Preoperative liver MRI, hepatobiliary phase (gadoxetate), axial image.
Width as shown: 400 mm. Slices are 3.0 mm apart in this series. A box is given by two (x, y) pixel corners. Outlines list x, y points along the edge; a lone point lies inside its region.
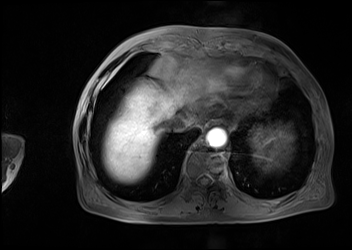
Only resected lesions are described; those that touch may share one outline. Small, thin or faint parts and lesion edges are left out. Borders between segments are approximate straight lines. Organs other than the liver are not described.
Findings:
- Segment II (left lateral section, superior): (175, 82)-(193, 106)
- Segment IV (left medial section): outline (144, 83) (150, 84) (158, 91) (162, 92) (168, 91) (174, 86) (178, 107) (170, 117) (132, 91) (137, 86)
- Segment VII (right posterior section, superior): (102, 126)-(161, 182)
- Segment VIII (right anterior section, superior): outline (131, 92) (170, 118) (169, 120) (164, 125) (159, 126) (106, 132) (111, 122) (118, 114) (124, 100)
This slice passes through no resected lesion.